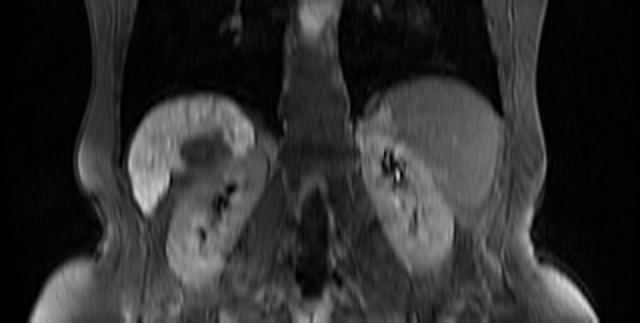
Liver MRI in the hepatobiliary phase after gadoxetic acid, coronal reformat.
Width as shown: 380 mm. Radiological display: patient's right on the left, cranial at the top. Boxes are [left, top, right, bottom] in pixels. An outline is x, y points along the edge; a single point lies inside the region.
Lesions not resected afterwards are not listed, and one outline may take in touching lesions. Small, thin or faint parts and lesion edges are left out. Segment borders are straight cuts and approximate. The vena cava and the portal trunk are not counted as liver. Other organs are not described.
The liver occupies [128, 96, 253, 211]. The spleen lies at [388, 76, 499, 226]. The hepatic lesion is seen at [178, 126, 233, 171], lying in segment VI, 34 mm across on this slice, darker than the surrounding parenchyma.